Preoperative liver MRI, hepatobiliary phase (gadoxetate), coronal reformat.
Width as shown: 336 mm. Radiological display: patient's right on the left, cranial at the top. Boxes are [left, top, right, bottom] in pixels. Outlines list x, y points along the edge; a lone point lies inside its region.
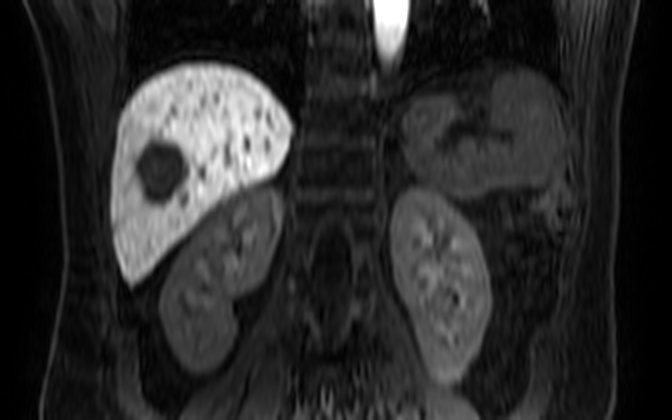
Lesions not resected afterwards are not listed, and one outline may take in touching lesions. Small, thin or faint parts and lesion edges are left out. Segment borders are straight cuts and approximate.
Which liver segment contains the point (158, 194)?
S6.
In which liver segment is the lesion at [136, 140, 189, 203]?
S6.
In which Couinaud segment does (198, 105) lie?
S7.
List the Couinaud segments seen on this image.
S6 and S7.